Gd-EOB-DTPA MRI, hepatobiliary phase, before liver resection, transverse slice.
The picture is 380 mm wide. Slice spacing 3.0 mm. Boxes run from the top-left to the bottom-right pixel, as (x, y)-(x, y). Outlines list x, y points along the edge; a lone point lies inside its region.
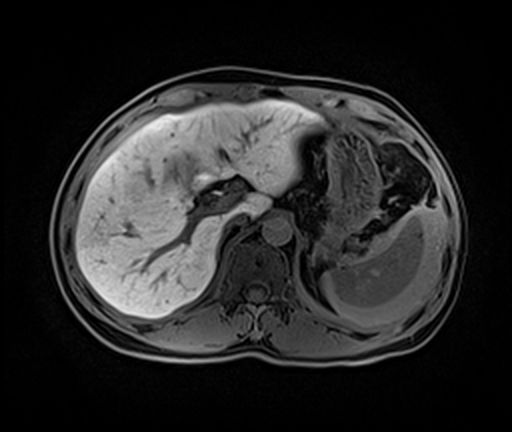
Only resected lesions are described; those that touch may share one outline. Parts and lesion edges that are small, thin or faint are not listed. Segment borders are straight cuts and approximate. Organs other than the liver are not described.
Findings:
- Segment I: outline (250, 192) (265, 194) (268, 198) (271, 198) (273, 205) (268, 205) (269, 209) (260, 213) (253, 221) (247, 213) (245, 215) (238, 213) (227, 223) (222, 223) (222, 216) (226, 212) (237, 208) (242, 202) (247, 202)
- Segment III: outline (268, 100) (285, 100) (309, 108) (327, 128) (327, 131) (308, 131) (297, 142) (297, 179) (275, 199) (256, 191) (239, 175) (229, 179) (224, 177) (216, 117) (216, 102) (245, 106)
- Segment IV: outline (214, 102) (223, 177) (208, 179) (201, 189) (132, 139) (132, 136) (154, 116) (181, 116) (186, 110) (201, 108)
- Segment V: outline (128, 138) (199, 188) (189, 192) (191, 205) (189, 211) (181, 218) (181, 233) (80, 233) (80, 212) (88, 193) (88, 180) (96, 168) and outline (206, 216) (217, 216) (221, 220) (221, 229) (219, 231) (190, 231) (194, 224) (201, 222)
- Segment VI: outline (150, 232) (181, 234) (180, 238) (187, 238) (188, 232) (219, 232) (215, 250) (215, 273) (211, 276) (211, 281) (195, 299) (180, 303) (165, 317) (138, 317) (116, 309) (100, 297) (78, 265) (78, 234)